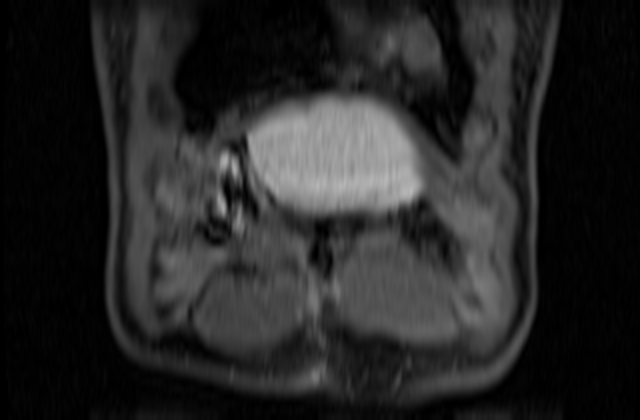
Gd-EOB-DTPA MRI, hepatobiliary phase, before liver resection, coronal reconstruction from the axial series.
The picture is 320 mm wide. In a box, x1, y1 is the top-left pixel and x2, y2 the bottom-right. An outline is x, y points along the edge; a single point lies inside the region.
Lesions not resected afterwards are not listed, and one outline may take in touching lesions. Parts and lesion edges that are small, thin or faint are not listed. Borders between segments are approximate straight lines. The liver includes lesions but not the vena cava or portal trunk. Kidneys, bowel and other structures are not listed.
The liver occupies x1=250 y1=98 x2=419 y2=209.
This slice passes through no resected lesion.